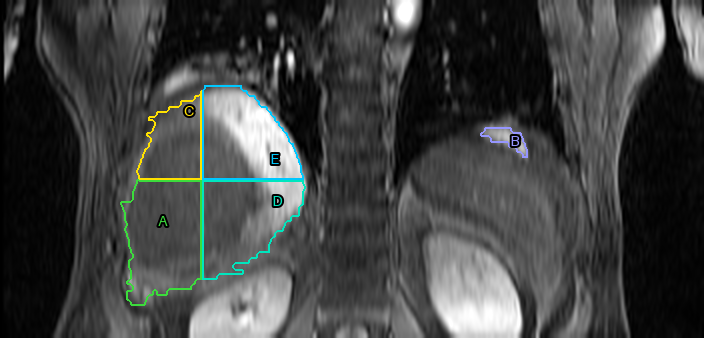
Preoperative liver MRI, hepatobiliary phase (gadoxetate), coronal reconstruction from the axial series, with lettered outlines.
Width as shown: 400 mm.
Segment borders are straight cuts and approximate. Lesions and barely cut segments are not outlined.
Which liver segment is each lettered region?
A: S5
B: S2
C: S8
D: S6
E: S7